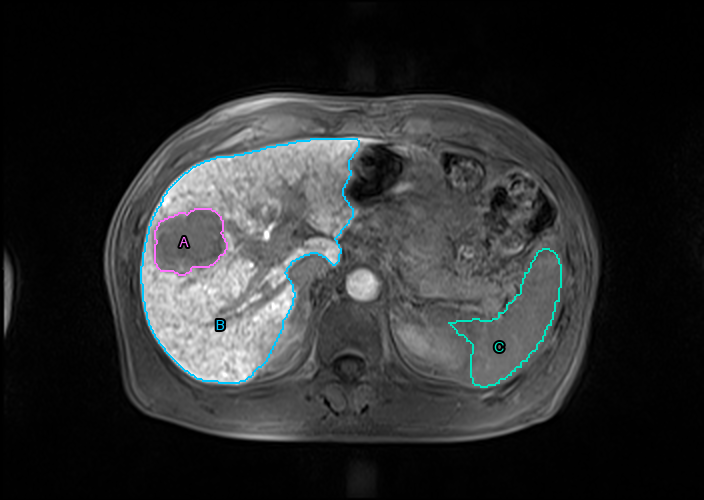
Liver MRI in the hepatobiliary phase after gadoxetic acid, axial slice, with lettered outlines.
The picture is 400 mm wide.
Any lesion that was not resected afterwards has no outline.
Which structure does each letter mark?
A: lesion (later resected)
B: liver
C: spleen